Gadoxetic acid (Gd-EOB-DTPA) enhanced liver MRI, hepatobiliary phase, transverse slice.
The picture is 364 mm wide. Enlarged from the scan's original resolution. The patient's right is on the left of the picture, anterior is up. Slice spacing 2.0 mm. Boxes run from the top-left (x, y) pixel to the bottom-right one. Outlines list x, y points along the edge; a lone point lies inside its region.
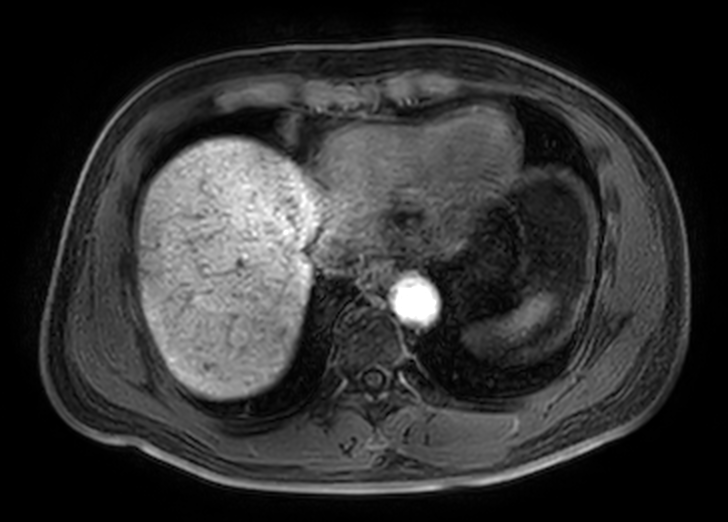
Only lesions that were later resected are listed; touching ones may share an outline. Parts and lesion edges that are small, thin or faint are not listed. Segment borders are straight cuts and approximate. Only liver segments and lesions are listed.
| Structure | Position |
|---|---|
| segment IV | outline 220,138 259,144 293,164 315,202 317,223 313,231 174,163 188,150 |
| segment VII | outline 286,254 301,254 309,268 309,285 291,355 277,377 265,387 237,397 212,397 186,385 170,369 148,323 142,272 |
| segment VIII | outline 172,162 307,230 309,235 301,253 142,271 140,218 144,202 152,182 |
This slice passes through no resected lesion.